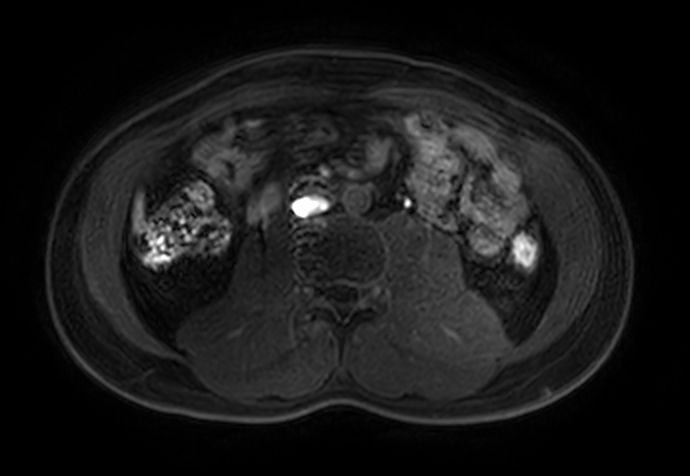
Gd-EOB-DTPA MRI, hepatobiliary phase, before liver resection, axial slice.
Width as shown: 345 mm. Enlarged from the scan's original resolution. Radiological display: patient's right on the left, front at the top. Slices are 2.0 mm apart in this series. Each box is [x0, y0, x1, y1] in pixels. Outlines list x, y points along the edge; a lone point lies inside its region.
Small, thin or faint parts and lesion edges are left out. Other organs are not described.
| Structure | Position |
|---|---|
| right paraspinal muscle group (erector spinae) | outline 288,302 297,306 296,324 309,326 327,338 333,350 327,377 313,391 297,397 272,393 224,399 208,389 196,373 196,352 245,332 |
| left paraspinal muscle group (erector spinae) | outline 392,308 407,314 434,336 495,356 495,373 459,399 432,399 421,393 384,397 364,389 350,373 352,342 358,337 360,326 379,324 392,315 |